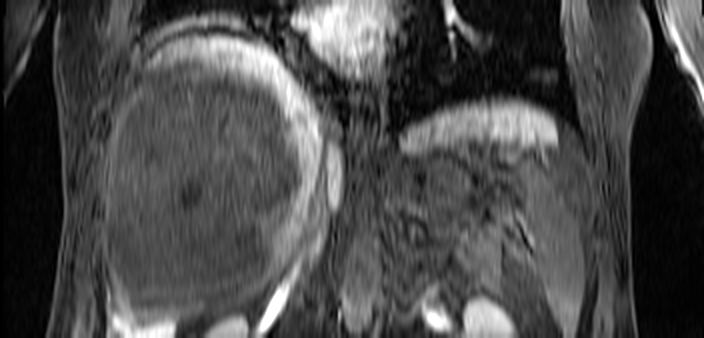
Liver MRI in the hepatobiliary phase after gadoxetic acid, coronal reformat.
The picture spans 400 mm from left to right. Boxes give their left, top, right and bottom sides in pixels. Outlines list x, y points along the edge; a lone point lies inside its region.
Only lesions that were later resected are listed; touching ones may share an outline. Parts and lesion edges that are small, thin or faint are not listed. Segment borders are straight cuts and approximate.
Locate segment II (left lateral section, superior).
Outline (463, 100) (532, 100) (551, 117) (557, 128) (559, 146) (433, 147) (430, 152) (400, 151) (398, 143) (406, 135) (407, 127) (418, 127) (421, 121) (438, 116) (441, 111) (456, 111).
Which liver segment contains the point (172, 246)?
Segment V (right anterior section, inferior).
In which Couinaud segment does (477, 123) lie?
Segment II (left lateral section, superior).
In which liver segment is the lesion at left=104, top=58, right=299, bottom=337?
Segments V and VIII.
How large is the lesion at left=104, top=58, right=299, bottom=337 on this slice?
About 173 mm.
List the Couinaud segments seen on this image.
Segments I, II, V and VIII.
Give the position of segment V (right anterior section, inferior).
Outline (111, 179) (305, 180) (307, 215) (289, 257) (280, 268) (269, 270) (266, 284) (245, 289) (244, 300) (215, 300) (206, 311) (184, 311) (171, 337) (108, 337) (108, 328) (114, 323) (108, 315) (108, 265) (102, 233).
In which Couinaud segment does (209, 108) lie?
Segment VIII (right anterior section, superior).
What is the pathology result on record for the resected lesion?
Hepatocellular carcinoma.